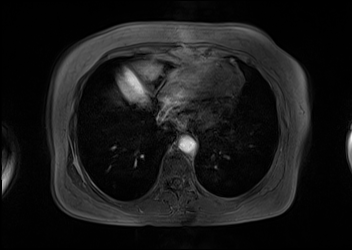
Liver MRI in the hepatobiliary phase after gadoxetic acid, transverse slice.
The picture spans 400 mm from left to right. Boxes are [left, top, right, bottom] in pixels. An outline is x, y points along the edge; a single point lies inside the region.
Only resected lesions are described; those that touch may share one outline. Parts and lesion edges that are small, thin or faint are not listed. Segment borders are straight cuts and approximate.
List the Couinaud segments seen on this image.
Segment VIII.
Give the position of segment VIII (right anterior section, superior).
Outline 128,70 131,71 137,77 144,88 144,95 141,100 129,99 120,89 119,81.
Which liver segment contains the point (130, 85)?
Segment VIII (right anterior section, superior).